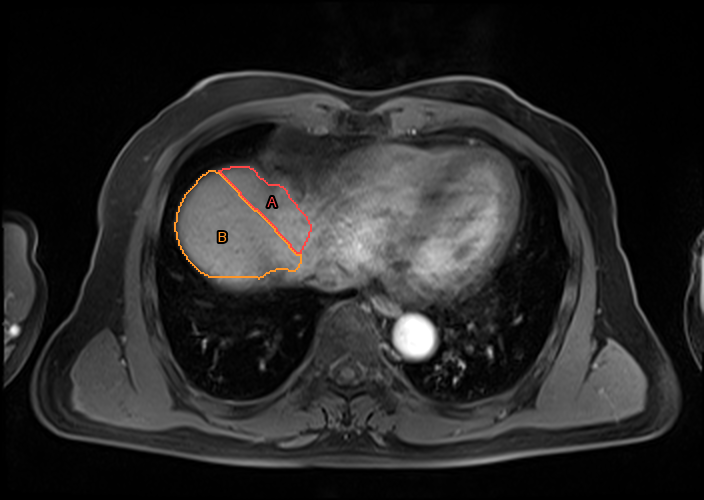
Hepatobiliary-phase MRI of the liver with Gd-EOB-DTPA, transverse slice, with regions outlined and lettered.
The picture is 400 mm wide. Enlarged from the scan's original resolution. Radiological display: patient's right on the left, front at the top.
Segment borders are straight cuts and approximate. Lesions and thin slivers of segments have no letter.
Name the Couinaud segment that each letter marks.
A: segment IV (left medial section)
B: segment VIII (right anterior section, superior)